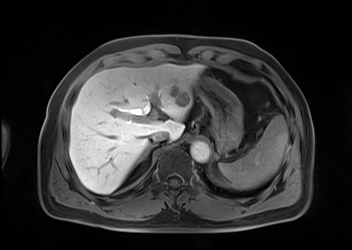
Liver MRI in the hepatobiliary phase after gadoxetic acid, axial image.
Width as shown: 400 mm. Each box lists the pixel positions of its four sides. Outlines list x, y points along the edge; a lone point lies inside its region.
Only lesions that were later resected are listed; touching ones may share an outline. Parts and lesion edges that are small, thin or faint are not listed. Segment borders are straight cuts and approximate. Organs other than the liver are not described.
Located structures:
- Segment I: (175, 129)
- Segment II: (175, 83)
- Segment IV: (138, 87)
- Segment VII: (101, 163)
- Segment VIII: (99, 111)
- Lesion: left=170, top=84, right=190, bottom=106; lying in segment II; longest diameter 30 mm here; hypointense to the surrounding liver